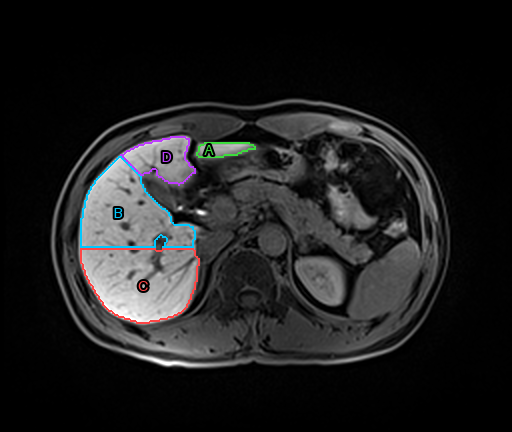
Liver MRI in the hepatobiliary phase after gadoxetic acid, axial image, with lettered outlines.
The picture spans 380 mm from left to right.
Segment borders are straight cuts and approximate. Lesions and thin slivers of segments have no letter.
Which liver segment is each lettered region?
A: segment III
B: segment V
C: segment VI
D: segment IV